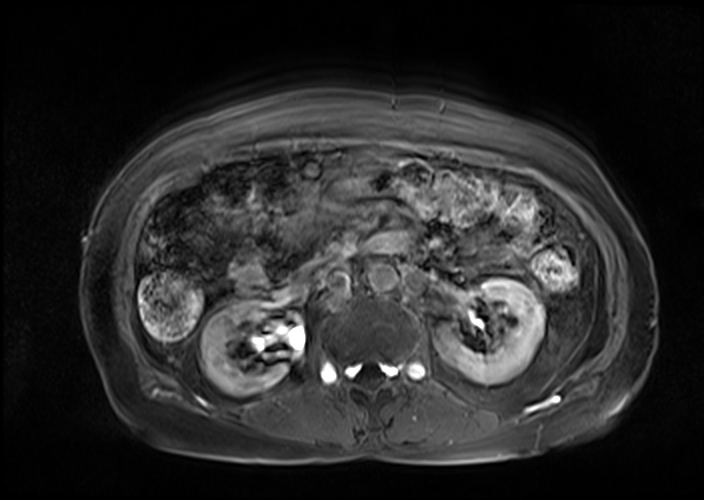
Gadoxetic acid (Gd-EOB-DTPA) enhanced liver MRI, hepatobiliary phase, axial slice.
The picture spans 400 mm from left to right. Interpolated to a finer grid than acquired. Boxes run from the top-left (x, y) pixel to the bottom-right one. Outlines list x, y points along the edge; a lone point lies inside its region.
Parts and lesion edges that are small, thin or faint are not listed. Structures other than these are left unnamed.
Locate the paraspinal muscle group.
Right paraspinal muscle group: outline 304,392 325,394 336,404 351,402 363,412 363,421 355,430 355,441 351,445 321,439 302,441 276,437 256,429 244,417 248,406 254,402 279,402 284,394. The left paraspinal muscle group is seen at (433, 418).